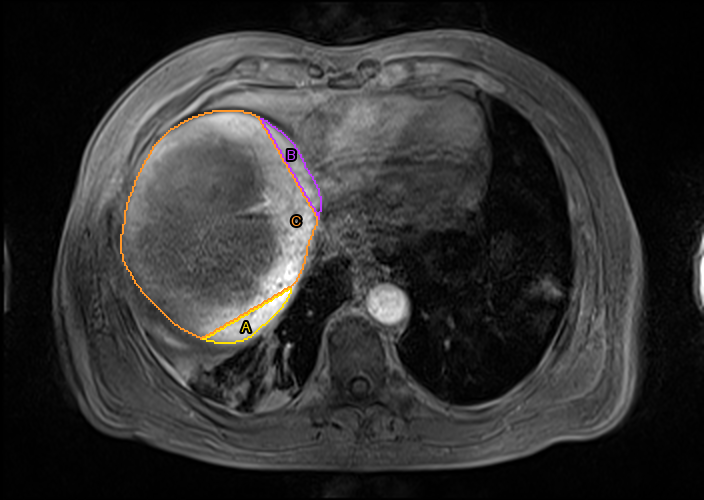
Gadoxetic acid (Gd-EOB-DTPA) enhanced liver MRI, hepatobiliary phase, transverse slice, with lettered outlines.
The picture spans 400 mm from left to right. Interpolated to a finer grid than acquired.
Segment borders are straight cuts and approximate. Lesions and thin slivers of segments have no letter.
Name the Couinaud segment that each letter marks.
A: Couinaud segment VII
B: Couinaud segment IV
C: Couinaud segment VIII